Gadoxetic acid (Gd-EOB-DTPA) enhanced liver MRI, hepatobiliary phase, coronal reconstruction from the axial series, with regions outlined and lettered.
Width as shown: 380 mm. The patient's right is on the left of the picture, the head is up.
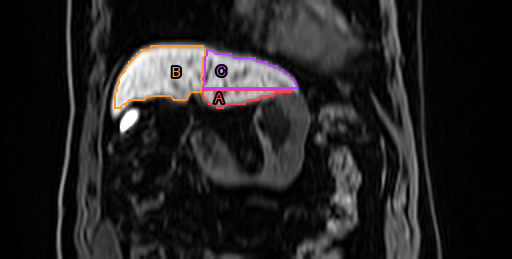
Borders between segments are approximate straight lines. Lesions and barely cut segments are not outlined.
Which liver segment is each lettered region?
A: segment III
B: segment IV
C: segment II